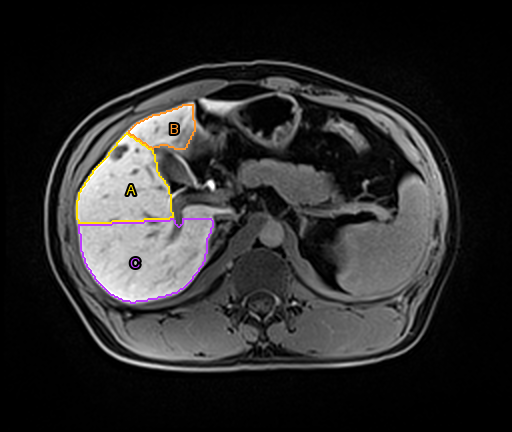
Liver MRI in the hepatobiliary phase after gadoxetic acid, transverse slice, with lettered outlines.
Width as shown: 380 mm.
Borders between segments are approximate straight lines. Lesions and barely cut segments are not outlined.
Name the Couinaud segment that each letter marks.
A: Couinaud segment V
B: Couinaud segment IV
C: Couinaud segment VI